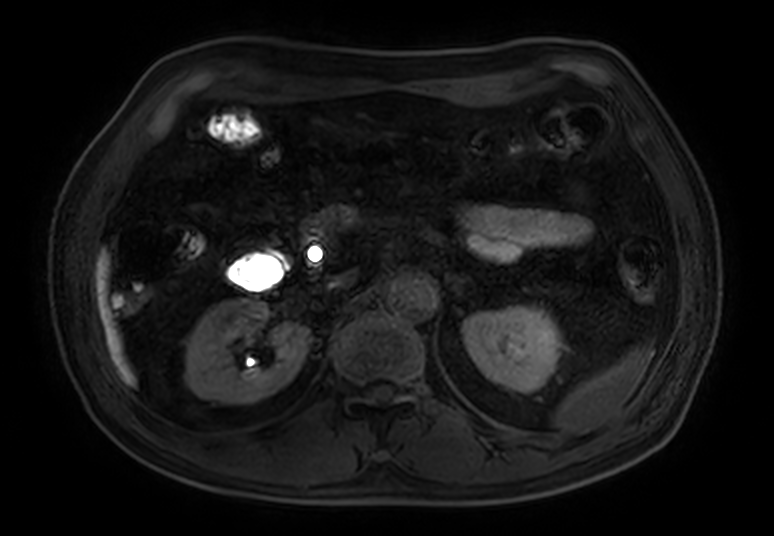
Gadoxetic acid (Gd-EOB-DTPA) enhanced liver MRI, hepatobiliary phase, transverse slice.
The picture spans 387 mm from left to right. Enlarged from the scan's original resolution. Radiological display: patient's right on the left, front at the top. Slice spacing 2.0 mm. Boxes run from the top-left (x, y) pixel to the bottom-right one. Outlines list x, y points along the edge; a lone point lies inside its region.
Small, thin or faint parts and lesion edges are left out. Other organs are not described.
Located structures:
- Spleen: outline 640,346 651,350 645,373 631,393 605,419 590,425 589,429 566,429 565,425 558,423 558,408 564,405 566,396 578,384 589,382 590,378 605,372 608,366 629,358
- Right paraspinal muscle group: outline 326,398 333,398 336,424 369,424 373,436 371,449 361,454 357,469 347,477 296,481 244,473 212,463 212,452 243,448 271,438 318,400
- Left paraspinal muscle group: outline 426,400 445,400 500,450 537,452 549,461 535,471 487,479 458,479 420,471 415,463 400,459 400,450 390,441 390,432 396,418 419,420 422,402